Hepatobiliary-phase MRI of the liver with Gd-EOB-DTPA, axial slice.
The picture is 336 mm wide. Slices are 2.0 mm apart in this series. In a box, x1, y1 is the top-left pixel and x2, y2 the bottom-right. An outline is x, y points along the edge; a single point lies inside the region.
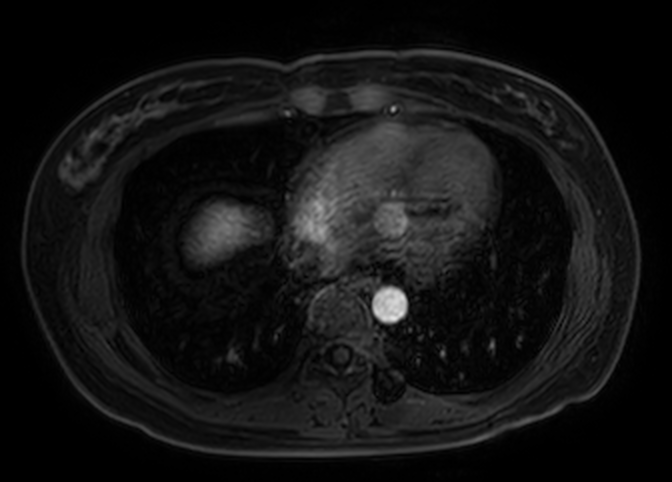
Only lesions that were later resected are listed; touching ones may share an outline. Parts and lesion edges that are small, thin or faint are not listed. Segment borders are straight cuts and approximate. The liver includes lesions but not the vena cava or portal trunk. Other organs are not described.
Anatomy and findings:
- Liver: x1=192 y1=208 x2=247 y2=257
This slice passes through no resected lesion.